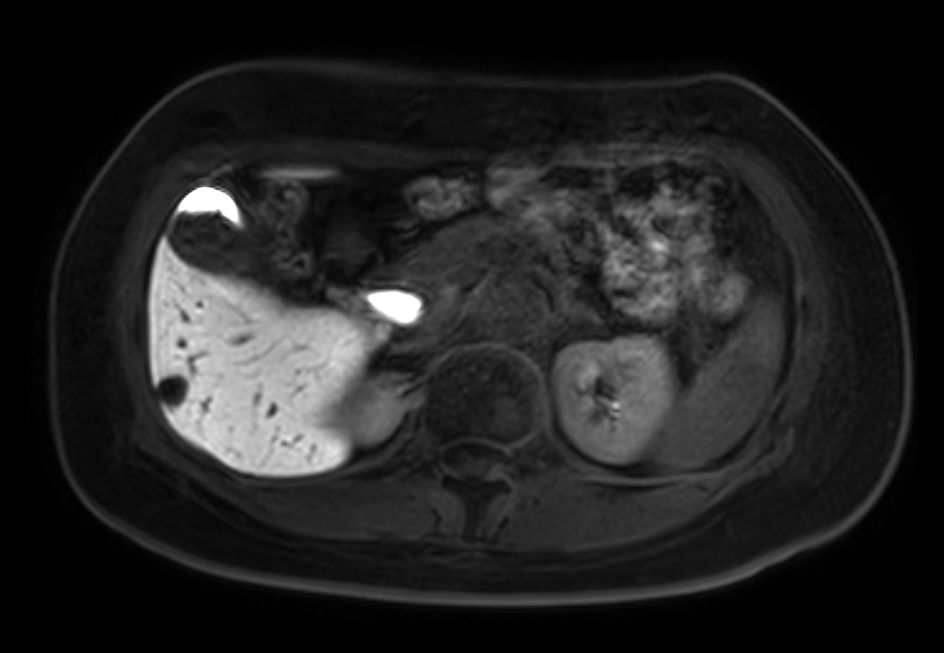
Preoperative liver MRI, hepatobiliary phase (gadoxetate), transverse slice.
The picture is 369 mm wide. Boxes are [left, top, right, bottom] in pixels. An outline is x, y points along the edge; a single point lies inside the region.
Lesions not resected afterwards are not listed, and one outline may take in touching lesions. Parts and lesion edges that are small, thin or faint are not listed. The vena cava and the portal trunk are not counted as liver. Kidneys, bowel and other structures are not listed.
Liver: [149, 243, 366, 474]. The spleen lies at outline 765,301 779,314 781,334 775,371 756,413 721,452 698,464 663,463 664,437 702,372 737,340 741,325. The right paraspinal muscle group occupies [253, 479, 462, 534]. The left paraspinal muscle group occupies [479, 485, 705, 545].